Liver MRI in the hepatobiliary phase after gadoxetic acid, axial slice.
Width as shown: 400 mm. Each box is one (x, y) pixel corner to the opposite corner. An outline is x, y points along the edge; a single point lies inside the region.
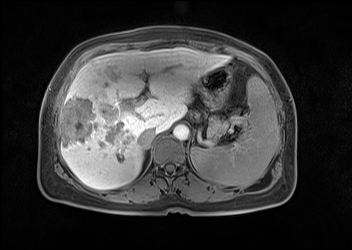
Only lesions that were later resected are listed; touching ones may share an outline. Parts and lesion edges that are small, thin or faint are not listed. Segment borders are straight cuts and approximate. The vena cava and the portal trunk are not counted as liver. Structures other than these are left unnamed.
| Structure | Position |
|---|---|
| liver | (60, 46) to (231, 189) |
| spleen | outline 252,79 258,79 263,85 273,109 273,149 264,168 255,177 232,184 202,172 192,159 192,152 196,148 232,150 237,148 248,136 252,128 249,120 252,108 249,102 248,86 |
| lesion 1 | (62, 96) to (97, 149) and (105, 66) to (119, 82); lying in Couinaud segment VIII; measuring 65 mm on this slice (largest piece); hypointense to the surrounding liver |
| lesion 2 | (104, 118) to (133, 150); lying in Couinaud segment VIII, extending into Couinaud segment VII; longest diameter 37 mm here |